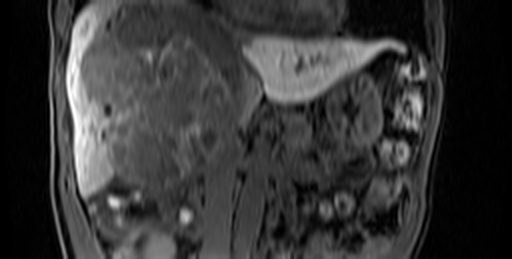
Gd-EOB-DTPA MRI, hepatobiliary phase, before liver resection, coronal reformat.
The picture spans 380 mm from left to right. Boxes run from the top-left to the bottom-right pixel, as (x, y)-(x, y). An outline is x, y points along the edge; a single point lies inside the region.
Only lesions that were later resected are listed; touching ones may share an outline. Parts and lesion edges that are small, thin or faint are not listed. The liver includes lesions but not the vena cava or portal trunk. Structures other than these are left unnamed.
The liver is seen at (66, 0)-(403, 197). The liver lesion lies at (80, 0)-(243, 189), 148 mm across on this slice, hypointense to the surrounding liver.